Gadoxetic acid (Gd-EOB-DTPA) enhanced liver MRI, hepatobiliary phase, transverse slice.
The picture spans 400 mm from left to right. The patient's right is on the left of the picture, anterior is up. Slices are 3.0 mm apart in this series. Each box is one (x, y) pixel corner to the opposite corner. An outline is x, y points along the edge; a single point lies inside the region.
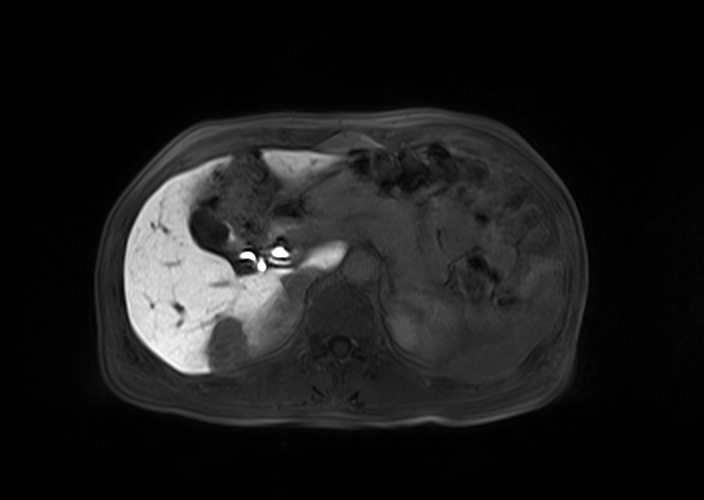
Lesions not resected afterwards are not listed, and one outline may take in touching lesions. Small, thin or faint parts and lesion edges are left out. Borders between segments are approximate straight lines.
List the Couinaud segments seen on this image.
Couinaud segments I, III, IV, V and VI.
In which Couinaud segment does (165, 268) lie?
Couinaud segment V.
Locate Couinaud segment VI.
Outline 270,288 281,288 281,295 259,326 253,353 245,365 229,371 182,371 162,359 130,325 130,316 136,314.
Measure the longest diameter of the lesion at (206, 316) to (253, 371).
About 33 mm.